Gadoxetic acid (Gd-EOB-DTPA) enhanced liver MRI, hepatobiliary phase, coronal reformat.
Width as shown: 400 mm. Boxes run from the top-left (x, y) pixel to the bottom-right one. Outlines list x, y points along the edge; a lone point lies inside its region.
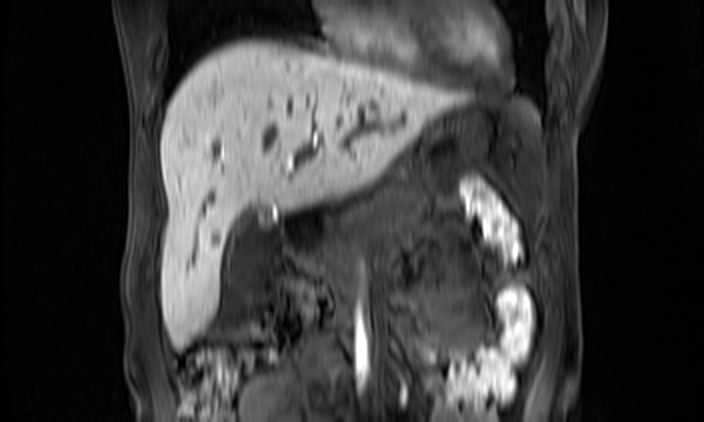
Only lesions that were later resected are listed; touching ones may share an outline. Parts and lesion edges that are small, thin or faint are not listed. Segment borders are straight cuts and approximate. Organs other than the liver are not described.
Segment II lies at outline 343,63 362,63 365,69 395,69 397,74 408,74 410,84 438,84 441,90 462,90 473,98 427,120 396,157 316,157 324,146 324,127 336,104. Segment III is seen at outline 315,158 390,158 391,162 372,184 365,184 362,189 337,194 335,199 310,199 310,164. Segment IV lies at outline 279,47 298,47 301,53 314,53 317,58 338,58 341,64 335,104 323,127 323,146 309,164 309,204 300,210 264,210 276,156 274,91 270,85 276,72. Segment V lies at outline 166,185 269,185 263,210 239,210 231,217 223,238 219,270 221,294 215,315 211,315 203,330 195,331 182,347 173,347 168,341 160,304 162,254 168,220. Segment VIII is seen at outline 237,37 274,37 277,42 293,43 277,48 269,85 275,138 271,183 165,184 160,138 168,101 199,58.
No resected lesion lies on this slice.